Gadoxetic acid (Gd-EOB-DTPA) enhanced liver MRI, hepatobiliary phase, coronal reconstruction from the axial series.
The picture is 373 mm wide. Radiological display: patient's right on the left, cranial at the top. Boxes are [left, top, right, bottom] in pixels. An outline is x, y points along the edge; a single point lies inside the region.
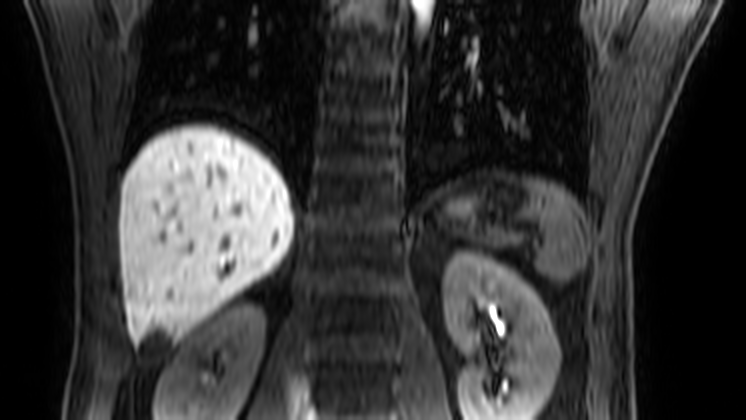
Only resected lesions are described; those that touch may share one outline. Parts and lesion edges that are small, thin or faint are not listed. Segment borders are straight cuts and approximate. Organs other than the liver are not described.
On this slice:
- S6: (176, 268)
- S7: (188, 168)
- Focal liver lesion: [138, 324, 173, 367]; in S6; measuring 23 mm on this slice; hypointense relative to the liver